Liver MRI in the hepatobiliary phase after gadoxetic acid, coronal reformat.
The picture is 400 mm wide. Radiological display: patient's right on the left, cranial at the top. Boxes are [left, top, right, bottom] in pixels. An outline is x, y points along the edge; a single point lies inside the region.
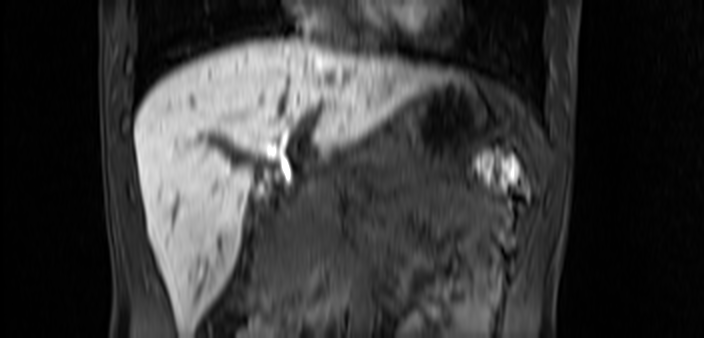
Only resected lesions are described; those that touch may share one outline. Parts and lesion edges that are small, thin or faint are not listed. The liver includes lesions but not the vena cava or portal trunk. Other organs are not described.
Anatomy and findings:
- Liver: outline 221,42 312,42 335,53 448,63 469,77 453,78 409,99 366,142 333,147 328,163 318,162 320,149 311,142 267,152 247,186 235,267 193,328 195,337 176,337 180,328 174,307 148,241 134,162 134,112 150,85 169,69
This slice passes through no resected lesion.